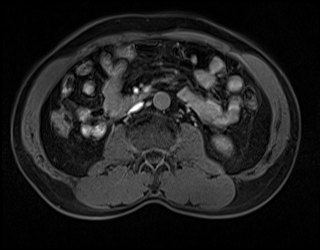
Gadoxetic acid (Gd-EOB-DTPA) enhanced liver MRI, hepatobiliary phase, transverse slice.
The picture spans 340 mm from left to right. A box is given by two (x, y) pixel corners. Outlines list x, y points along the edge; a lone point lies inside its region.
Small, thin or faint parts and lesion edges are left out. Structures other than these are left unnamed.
The right paraspinal muscle group lies at (76, 166)-(151, 207). The left paraspinal muscle group is seen at (162, 165)-(234, 208).